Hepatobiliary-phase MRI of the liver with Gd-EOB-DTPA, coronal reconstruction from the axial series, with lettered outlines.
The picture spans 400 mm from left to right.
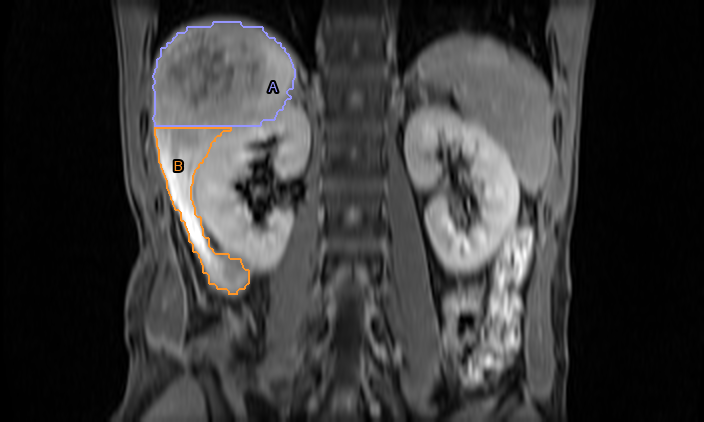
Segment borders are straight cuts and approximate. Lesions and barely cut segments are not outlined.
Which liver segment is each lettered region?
A: S7
B: S6